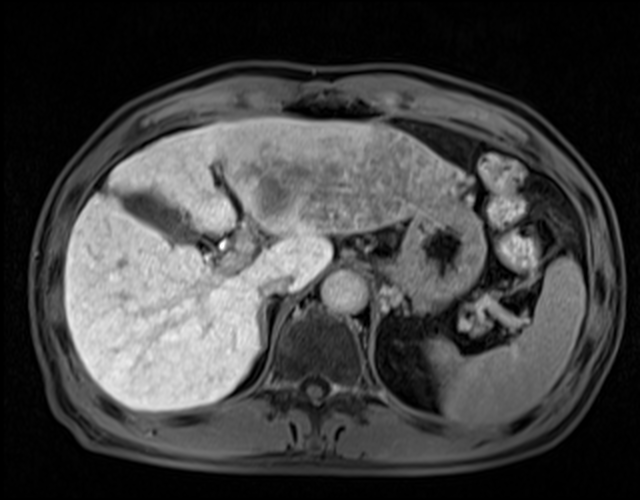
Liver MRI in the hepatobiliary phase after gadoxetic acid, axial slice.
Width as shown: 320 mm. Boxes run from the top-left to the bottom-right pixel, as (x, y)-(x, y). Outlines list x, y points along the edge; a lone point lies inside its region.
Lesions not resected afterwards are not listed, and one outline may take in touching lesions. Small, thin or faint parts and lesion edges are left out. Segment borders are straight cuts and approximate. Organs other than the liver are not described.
On this slice:
- Segment 1: (303, 259)
- Segment 3: (292, 177)
- Segment 4: (177, 166)
- Segment 5: (111, 254)
- Segment 6: (158, 353)
- Lesion: (228, 124)-(469, 231); located in segment 3; measuring 118 mm on this slice